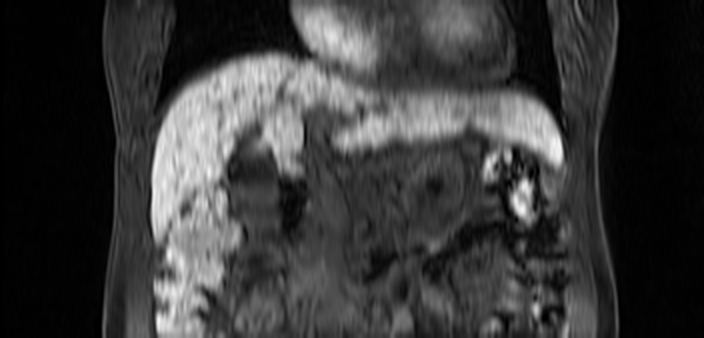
Preoperative liver MRI, hepatobiliary phase (gadoxetate), coronal reconstruction from the axial series.
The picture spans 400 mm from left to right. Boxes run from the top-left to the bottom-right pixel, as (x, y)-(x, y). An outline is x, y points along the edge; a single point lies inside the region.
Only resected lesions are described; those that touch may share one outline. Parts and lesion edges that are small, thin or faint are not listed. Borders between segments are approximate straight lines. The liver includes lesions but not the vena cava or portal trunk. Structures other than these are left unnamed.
{"liver": "outline (245, 53) (284, 53) (383, 95) (528, 95) (553, 117) (563, 162) (557, 168) (536, 147) (501, 142) (478, 126) (454, 136) (385, 136) (380, 147) (335, 147) (336, 128) (352, 127) (352, 117) (303, 110) (298, 163) (277, 163) (260, 136) (237, 136) (219, 178) (183, 196) (157, 247) (152, 170) (170, 107) (186, 85)"}
No lesion that was later resected is cut by this slice.